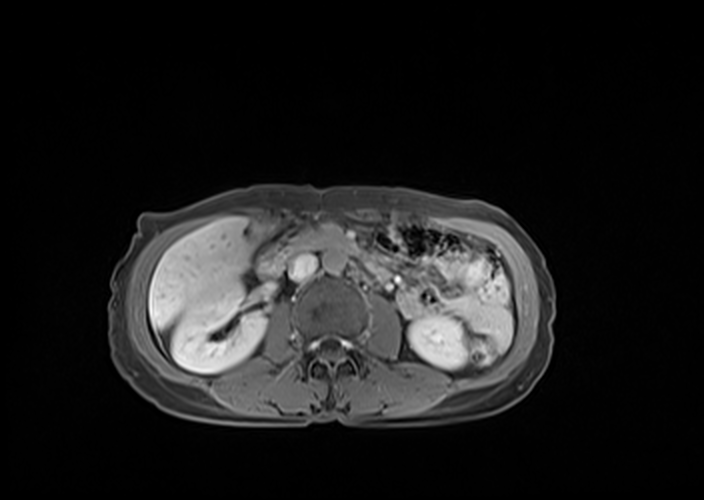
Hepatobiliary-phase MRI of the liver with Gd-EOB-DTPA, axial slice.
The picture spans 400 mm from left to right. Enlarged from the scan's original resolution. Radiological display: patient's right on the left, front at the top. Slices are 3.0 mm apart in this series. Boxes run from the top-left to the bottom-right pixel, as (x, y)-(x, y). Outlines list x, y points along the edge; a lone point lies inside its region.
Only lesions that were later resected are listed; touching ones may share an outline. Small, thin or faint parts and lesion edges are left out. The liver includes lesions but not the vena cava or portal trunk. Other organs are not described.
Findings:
- Liver: outline (224, 218) (245, 220) (245, 265) (227, 283) (186, 303) (163, 329) (154, 329) (150, 325) (150, 284) (164, 254) (188, 234)
- Right paraspinal musculature: outline (284, 372) (289, 372) (296, 384) (307, 380) (321, 388) (319, 399) (313, 405) (306, 405) (303, 413) (272, 411) (269, 415) (242, 415) (222, 405) (212, 395) (212, 380) (216, 378) (271, 378)
- Left paraspinal musculature: outline (366, 372) (429, 372) (439, 380) (439, 391) (429, 405) (409, 413) (388, 415) (378, 409) (350, 415) (345, 407) (334, 407) (334, 386) (340, 380) (350, 378) (361, 382)